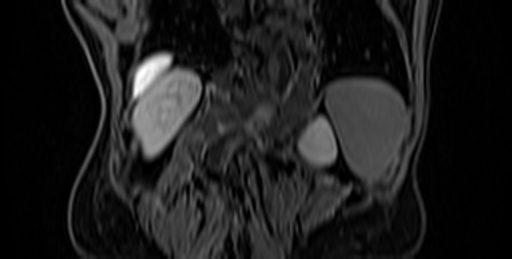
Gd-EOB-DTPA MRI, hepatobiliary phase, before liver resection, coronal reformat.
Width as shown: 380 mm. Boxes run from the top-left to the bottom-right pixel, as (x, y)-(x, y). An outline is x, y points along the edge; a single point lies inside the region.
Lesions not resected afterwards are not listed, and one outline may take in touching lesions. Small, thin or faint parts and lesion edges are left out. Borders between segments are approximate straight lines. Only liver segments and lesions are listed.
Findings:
- Segment 7: outline (158, 53) (167, 53) (169, 57) (169, 63) (165, 71) (161, 72) (140, 92) (135, 92) (134, 86) (136, 83) (136, 74) (138, 69) (140, 69) (142, 65) (150, 59) (150, 57) (156, 57)